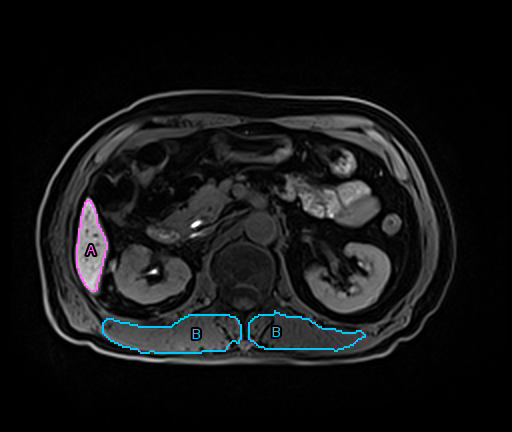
Preoperative liver MRI, hepatobiliary phase (gadoxetate), transverse slice, with lettered outlines.
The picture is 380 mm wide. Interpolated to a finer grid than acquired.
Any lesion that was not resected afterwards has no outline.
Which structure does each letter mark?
A: liver
B: paraspinal muscle group (erector spinae)